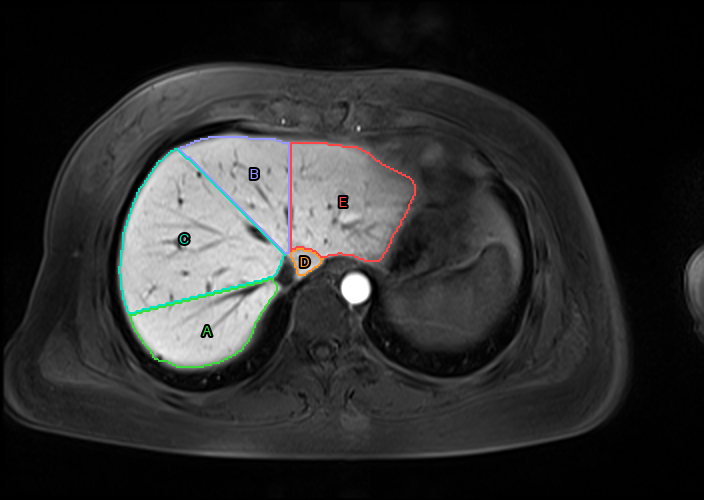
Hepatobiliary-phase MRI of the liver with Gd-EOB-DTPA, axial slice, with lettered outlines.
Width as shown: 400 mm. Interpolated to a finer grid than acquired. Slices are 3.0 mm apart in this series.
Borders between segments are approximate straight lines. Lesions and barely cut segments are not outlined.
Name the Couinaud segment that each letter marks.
A: S7
B: S4
C: S8
D: S1
E: S2